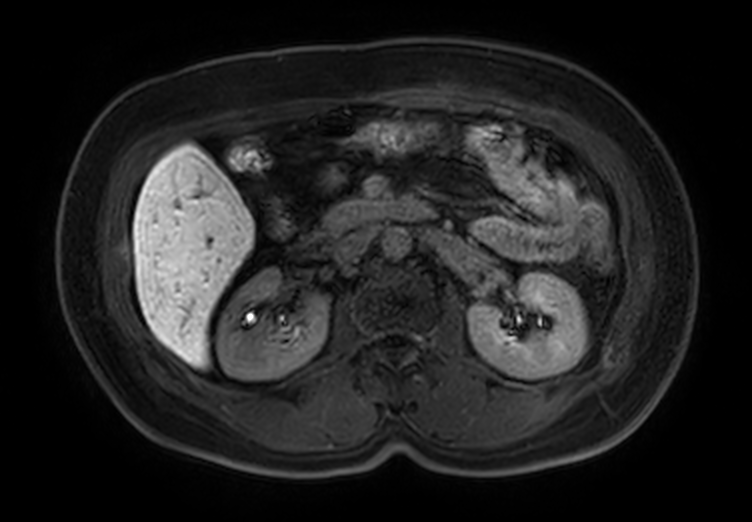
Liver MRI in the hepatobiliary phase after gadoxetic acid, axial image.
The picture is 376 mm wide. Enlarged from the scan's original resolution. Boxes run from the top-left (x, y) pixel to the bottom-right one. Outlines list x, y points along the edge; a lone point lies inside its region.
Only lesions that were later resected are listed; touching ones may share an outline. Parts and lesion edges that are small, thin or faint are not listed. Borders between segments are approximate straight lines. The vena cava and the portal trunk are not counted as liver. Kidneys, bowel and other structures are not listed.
Liver: (134, 146) to (253, 365). Right paraspinal muscle group (erector spinae): (232, 370) to (385, 449). The left paraspinal muscle group (erector spinae) lies at (404, 368) to (543, 441).